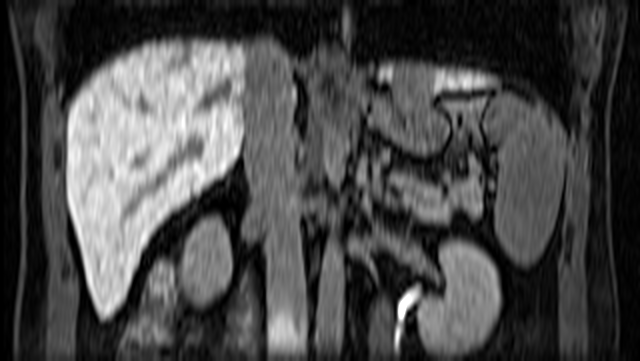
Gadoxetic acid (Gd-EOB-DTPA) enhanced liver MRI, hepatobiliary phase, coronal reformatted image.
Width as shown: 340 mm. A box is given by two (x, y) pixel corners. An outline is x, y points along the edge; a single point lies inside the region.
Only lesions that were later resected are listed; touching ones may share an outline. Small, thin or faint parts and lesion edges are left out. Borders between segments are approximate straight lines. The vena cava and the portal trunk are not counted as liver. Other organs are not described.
{"liver": "outline (179, 34) (220, 39) (223, 45) (236, 45) (245, 57) (239, 97) (241, 139) (229, 167) (200, 191) (193, 191) (178, 208) (171, 208) (149, 232) (125, 297) (110, 315) (101, 315) (86, 280) (66, 190) (70, 114) (92, 74) (106, 68) (115, 56) (148, 45) (151, 39) (177, 39) and outline (395, 62) (428, 62) (431, 68) (472, 68) (475, 73) (488, 73) (497, 83) (475, 84) (472, 89) (441, 89) (435, 100) (429, 102) (426, 112) (387, 112) (380, 102) (390, 100) (394, 86) (382, 74)", "spleen": "outline (497, 96) (520, 96) (529, 107) (545, 102) (545, 122) (554, 124) (561, 136) (561, 184) (551, 229) (532, 264) (510, 258) (496, 229) (502, 148) (488, 133) (486, 119)", "focal liver lesion": "outline (397, 62) (428, 62) (431, 68) (437, 69) (437, 94) (426, 112) (387, 112) (380, 105) (390, 100) (394, 88) (390, 74); lying in segment II; longest diameter 36 mm here; hypointense relative to the liver"}